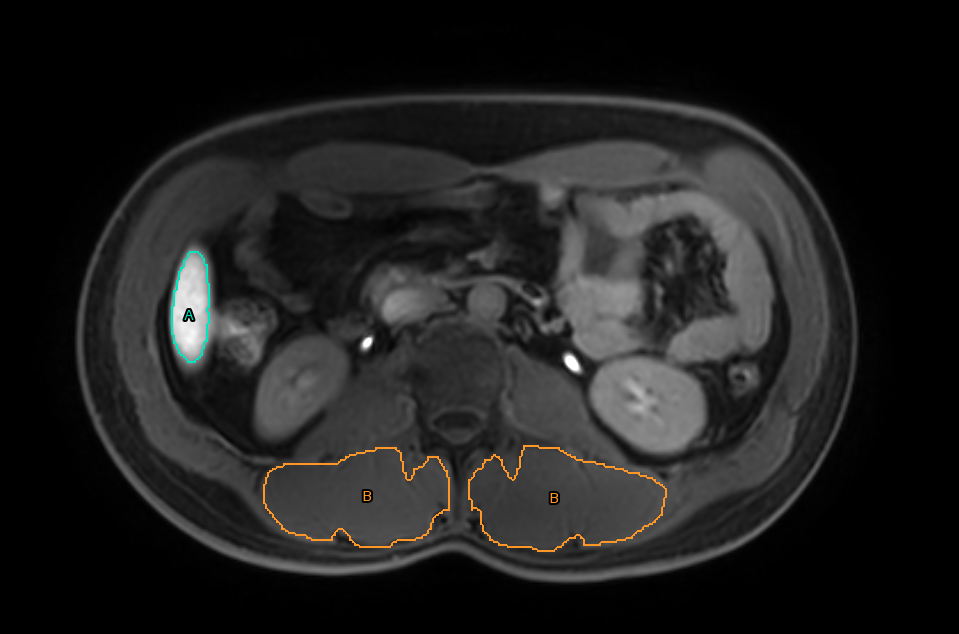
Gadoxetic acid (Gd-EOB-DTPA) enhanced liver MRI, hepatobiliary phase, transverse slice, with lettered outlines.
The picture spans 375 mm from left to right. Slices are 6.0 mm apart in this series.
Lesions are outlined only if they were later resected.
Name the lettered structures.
A: liver
B: paraspinal muscle group